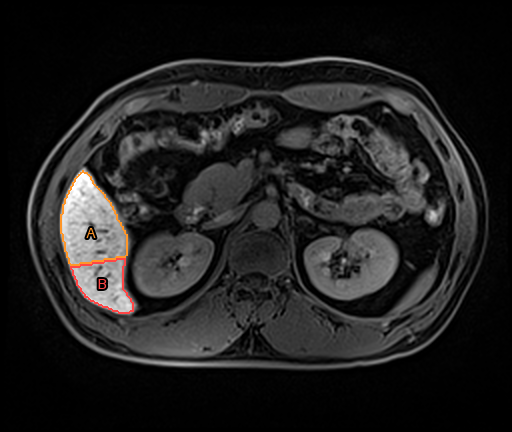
Gd-EOB-DTPA MRI, hepatobiliary phase, before liver resection, transverse slice, with regions outlined and lettered.
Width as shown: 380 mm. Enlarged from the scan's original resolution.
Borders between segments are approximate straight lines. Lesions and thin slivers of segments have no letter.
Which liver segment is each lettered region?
A: S5
B: S6